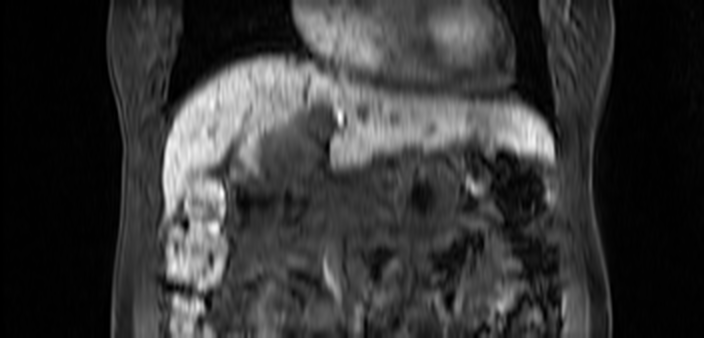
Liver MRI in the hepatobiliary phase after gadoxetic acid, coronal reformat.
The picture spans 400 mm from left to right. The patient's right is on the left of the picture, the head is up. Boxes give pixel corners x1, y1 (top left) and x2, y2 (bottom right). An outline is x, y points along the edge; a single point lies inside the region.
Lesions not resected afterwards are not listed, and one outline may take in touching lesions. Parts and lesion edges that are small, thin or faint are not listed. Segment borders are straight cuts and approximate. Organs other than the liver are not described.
Located structures:
- Couinaud segment II: (353, 102)
- Couinaud segment III: (355, 143)
- Couinaud segment IV: (284, 155)
- Couinaud segment V: (193, 147)
- Couinaud segment VIII: (241, 93)
- Focal liver lesion: x1=248 y1=112 x2=325 y2=184; in Couinaud segment IV; longest diameter 45 mm here; hypointense to the surrounding liver